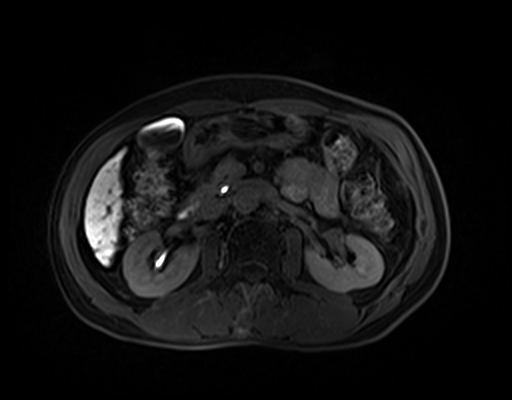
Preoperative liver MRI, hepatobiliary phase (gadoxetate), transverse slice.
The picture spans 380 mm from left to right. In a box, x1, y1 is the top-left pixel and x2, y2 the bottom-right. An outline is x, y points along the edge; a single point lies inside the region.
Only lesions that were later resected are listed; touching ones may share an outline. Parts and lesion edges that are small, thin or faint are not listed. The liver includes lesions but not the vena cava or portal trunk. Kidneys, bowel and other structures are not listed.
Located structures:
- Liver: outline 120,152 117,179 121,191 115,224 115,241 109,261 102,263 86,235 86,200 94,178 102,166
- Right back muscle group (paraspinal): outline 228,292 237,292 243,309 239,323 227,333 176,337 160,333 144,321 146,312 179,302 190,294 211,294 221,306
- Left back muscle group (paraspinal): outline 302,292 326,302 359,306 357,325 349,333 337,337 286,337 268,335 260,329 258,306 262,296 277,294 277,309 285,312 288,298 292,294
No lesion that was later resected is cut by this slice.